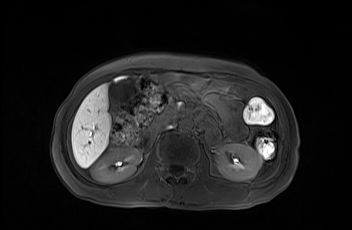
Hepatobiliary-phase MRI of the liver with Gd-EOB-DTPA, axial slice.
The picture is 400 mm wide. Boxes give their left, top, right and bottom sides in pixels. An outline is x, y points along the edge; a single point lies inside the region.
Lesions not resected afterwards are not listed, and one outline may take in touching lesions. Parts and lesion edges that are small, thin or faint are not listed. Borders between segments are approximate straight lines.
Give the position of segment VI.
Outline (72, 134) (109, 136) (109, 139) (102, 153) (88, 167) (83, 168) (77, 163) (73, 154).
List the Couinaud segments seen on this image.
Segments V and VI.
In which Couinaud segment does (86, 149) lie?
Segment VI.